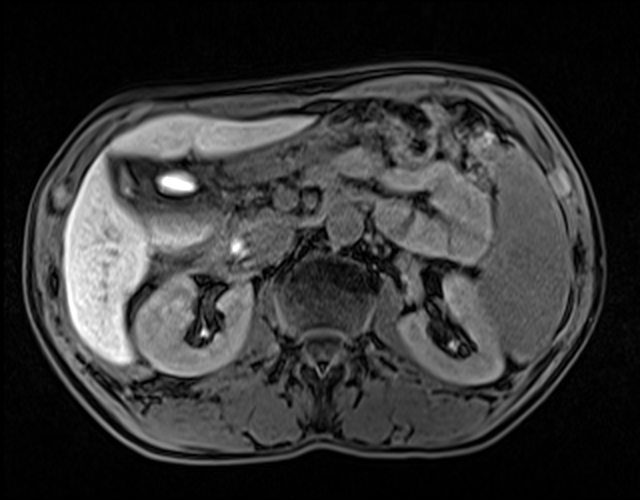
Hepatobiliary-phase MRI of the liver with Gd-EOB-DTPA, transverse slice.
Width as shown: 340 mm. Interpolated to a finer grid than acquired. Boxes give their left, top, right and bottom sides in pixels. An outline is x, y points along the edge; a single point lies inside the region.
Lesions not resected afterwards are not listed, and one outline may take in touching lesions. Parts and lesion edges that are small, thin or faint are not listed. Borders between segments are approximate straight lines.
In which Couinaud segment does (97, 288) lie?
Segment VI.
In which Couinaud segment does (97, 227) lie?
Segment V.
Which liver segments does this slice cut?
Segments III, IV, V and VI.
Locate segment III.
Outline (304, 114) (319, 114) (321, 119) (295, 133) (261, 145) (225, 153) (206, 153) (196, 145) (200, 120) (206, 118) (269, 120).
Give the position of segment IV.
Outline (168, 116) (199, 118) (195, 145) (171, 157) (124, 153) (112, 147) (116, 138) (146, 122).
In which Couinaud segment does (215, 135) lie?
Segment III.